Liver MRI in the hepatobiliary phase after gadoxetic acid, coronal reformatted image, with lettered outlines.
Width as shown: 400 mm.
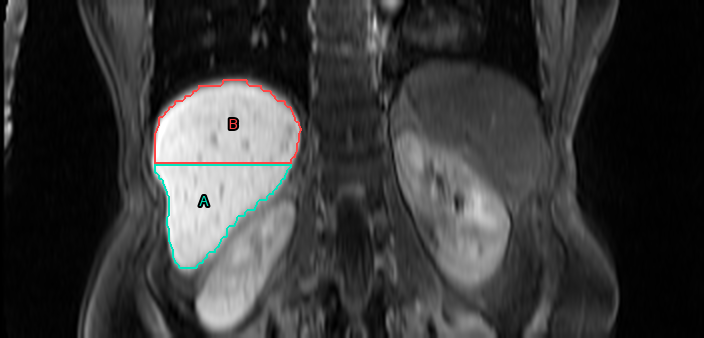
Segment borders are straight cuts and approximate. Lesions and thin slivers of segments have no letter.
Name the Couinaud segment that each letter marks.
A: Couinaud segment VI
B: Couinaud segment VII